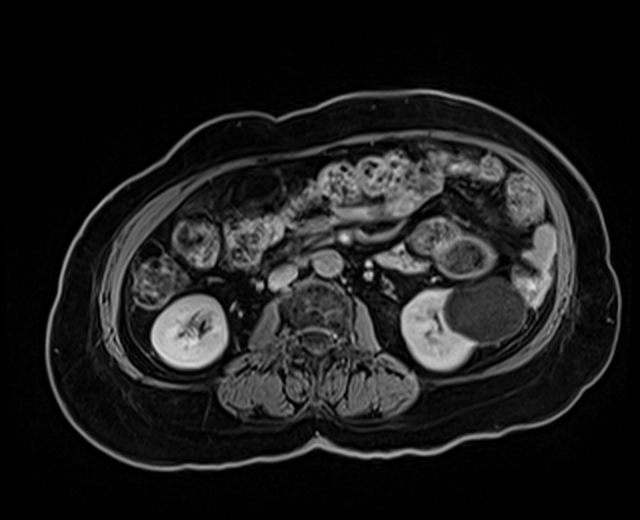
Hepatobiliary-phase MRI of the liver with Gd-EOB-DTPA, axial image.
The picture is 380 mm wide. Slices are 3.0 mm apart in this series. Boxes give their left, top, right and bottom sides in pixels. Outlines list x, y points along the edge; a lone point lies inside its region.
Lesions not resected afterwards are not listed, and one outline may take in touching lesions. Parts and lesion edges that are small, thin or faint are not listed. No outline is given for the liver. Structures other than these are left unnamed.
The right paraspinal musculature is seen at left=218, top=370, right=307, bottom=415. The left paraspinal musculature occupies left=322, top=368, right=419, bottom=415.